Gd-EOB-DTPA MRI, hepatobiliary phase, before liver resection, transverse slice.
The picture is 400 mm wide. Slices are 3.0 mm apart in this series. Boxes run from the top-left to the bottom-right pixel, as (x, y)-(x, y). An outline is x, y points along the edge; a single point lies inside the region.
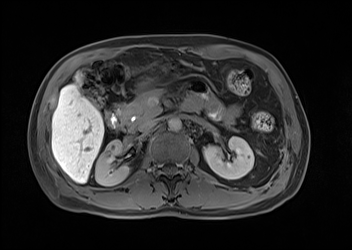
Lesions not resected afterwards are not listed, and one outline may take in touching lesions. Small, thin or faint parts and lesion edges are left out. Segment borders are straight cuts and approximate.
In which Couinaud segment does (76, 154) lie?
Couinaud segment VI.
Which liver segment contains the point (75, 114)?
Couinaud segment V.
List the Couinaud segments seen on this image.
Couinaud segments V and VI.